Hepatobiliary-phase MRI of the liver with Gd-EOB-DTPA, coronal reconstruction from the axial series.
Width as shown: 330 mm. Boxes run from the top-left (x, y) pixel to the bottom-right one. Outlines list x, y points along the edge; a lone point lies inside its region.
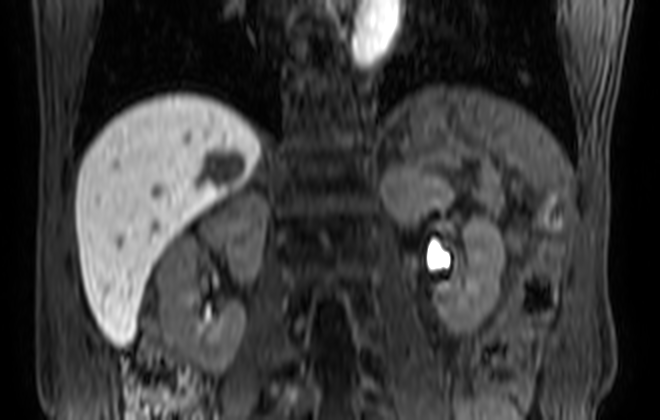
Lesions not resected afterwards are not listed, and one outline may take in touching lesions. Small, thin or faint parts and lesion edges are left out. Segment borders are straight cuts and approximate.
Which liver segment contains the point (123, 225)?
Segment VI.
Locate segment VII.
Outline 175,92 214,100 249,125 257,137 259,154 246,179 78,179 86,153 117,116 145,100 172,96.
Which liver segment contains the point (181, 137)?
Segment VII.
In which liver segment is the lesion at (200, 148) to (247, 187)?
Segment VII.
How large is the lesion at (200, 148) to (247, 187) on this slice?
About 24 mm.
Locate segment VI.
Outline 78,180 241,180 193,215 161,249 143,285 135,330 126,343 115,343 106,334 86,294 76,230.
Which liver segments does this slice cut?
Segments VI and VII.